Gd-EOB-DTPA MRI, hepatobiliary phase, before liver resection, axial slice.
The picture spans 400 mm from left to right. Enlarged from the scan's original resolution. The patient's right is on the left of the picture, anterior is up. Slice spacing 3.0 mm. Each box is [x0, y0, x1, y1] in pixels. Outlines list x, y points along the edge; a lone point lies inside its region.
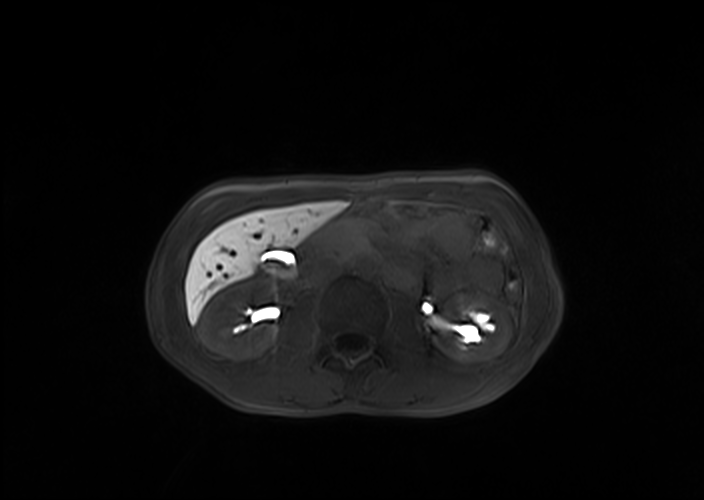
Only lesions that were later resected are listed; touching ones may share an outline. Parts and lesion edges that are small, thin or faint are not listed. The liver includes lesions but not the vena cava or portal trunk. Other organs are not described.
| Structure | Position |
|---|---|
| liver | outline 312,202 347,202 349,205 299,245 291,249 272,245 269,251 259,256 255,271 222,285 205,302 197,323 188,323 186,272 200,242 214,228 246,212 |
| right paraspinal musculature | (288, 379) |
| left paraspinal musculature | (416, 380) |